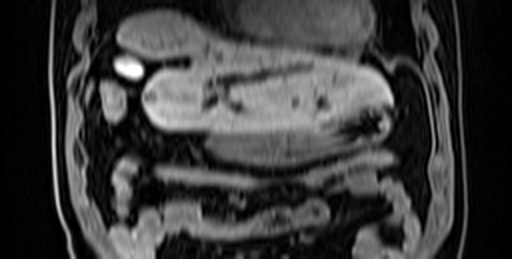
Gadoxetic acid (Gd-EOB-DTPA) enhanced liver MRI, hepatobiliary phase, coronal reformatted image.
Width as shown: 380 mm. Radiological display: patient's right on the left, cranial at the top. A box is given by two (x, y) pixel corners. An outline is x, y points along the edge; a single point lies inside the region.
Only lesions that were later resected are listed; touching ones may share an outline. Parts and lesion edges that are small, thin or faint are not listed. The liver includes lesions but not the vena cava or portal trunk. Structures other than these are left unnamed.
The liver lies at outline (141, 8) (180, 12) (202, 32) (214, 32) (216, 40) (241, 49) (317, 49) (317, 57) (373, 65) (393, 94) (393, 108) (349, 112) (319, 128) (165, 133) (150, 124) (142, 90) (156, 69) (189, 69) (190, 57) (171, 60) (127, 52) (117, 44) (122, 25). Lesion: outline (145, 93) (154, 93) (155, 94) (155, 104) (144, 104) (144, 94), measuring 11 mm on this slice.